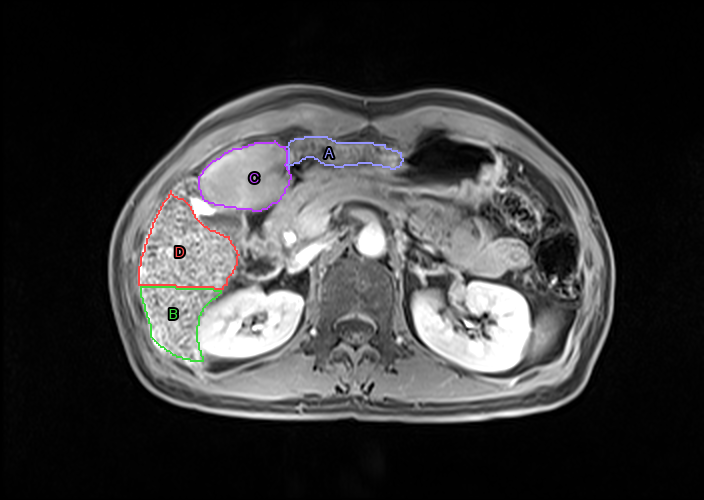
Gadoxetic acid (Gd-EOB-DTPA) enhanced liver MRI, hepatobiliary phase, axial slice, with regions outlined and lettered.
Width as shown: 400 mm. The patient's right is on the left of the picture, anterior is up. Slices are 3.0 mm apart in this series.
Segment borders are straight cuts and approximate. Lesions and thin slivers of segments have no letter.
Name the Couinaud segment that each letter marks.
A: segment III (left lateral section, inferior)
B: segment VI (right posterior section, inferior)
C: segment IV (left medial section)
D: segment V (right anterior section, inferior)